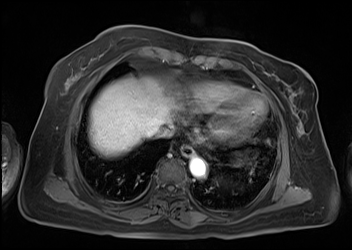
Gadoxetic acid (Gd-EOB-DTPA) enhanced liver MRI, hepatobiliary phase: 8 axial slices through the liver, ordered from head to feet.
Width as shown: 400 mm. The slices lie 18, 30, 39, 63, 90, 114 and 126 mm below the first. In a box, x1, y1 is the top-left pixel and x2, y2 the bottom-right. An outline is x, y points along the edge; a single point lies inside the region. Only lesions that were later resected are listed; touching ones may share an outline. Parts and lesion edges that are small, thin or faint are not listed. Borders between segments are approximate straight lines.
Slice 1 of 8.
Shows segments II, IV, VII and VIII.
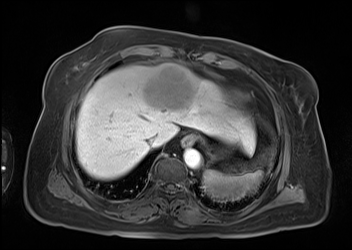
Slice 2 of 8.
Shows segments I, II, IV, VII and VIII. Focal liver lesion at x1=144 y1=63 x2=197 y2=111, in segment II with extension into segment IV, 62 mm across on this slice, darker than the surrounding parenchyma.
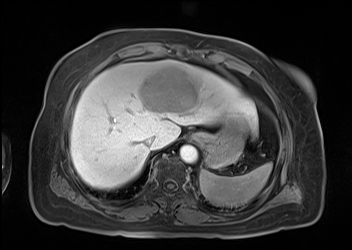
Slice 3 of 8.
Shows segments I, II, IV, VII and VIII. Focal liver lesion at x1=139 y1=63 x2=197 y2=112, located in segment II with extension into segment IV, measuring 68 mm on this slice, hypointense relative to the liver.
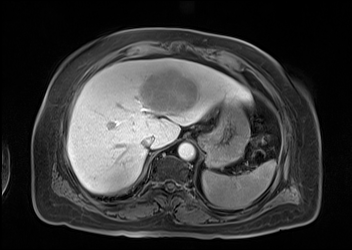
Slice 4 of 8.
Shows segments I, II, IV, VII and VIII. Focal liver lesion at x1=140 y1=66 x2=197 y2=112, in segment II, extending into segment IV, 67 mm across on this slice, hypointense relative to the liver.
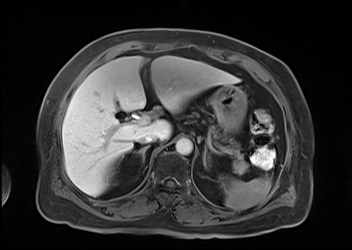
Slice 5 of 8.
Shows segments I, III, IV, V and VI.
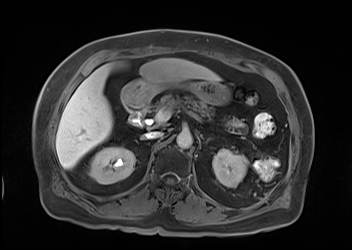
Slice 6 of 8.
Shows segments III, V and VI.
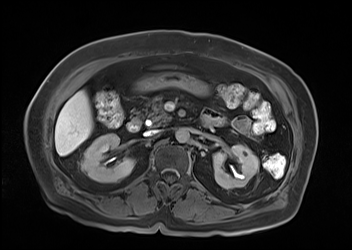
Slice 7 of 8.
Shows the liver.
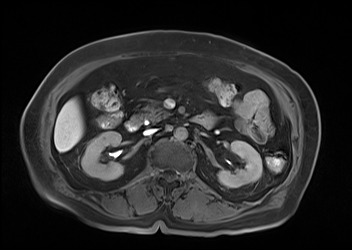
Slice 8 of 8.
Shows the liver.
Impression: focal liver lesion in segment II, extending into segment IV, up to 69 mm across; later resected.